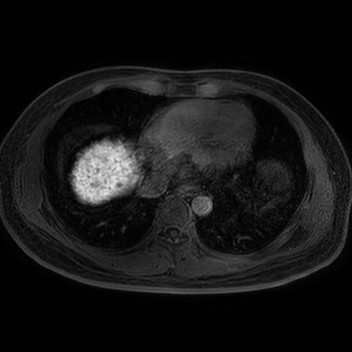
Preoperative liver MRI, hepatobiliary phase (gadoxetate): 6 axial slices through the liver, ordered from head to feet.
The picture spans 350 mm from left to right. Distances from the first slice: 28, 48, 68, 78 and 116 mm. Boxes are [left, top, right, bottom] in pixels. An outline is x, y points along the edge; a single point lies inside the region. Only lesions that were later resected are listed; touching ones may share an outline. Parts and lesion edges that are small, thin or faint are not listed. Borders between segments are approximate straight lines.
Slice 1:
Seen here: segments IV and VIII.
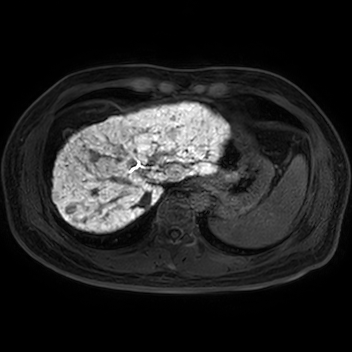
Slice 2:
Seen here: segments I, II, IV, VII and VIII.
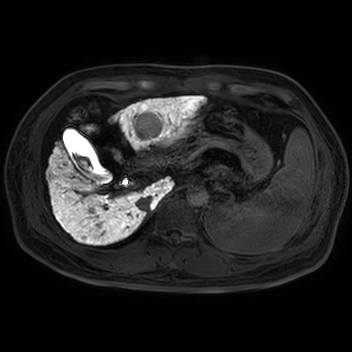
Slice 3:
Seen here: segments I, III, V and VI. Liver lesion at [134, 112, 162, 140], in segment III, 30 mm across on this slice, hypointense relative to the liver.
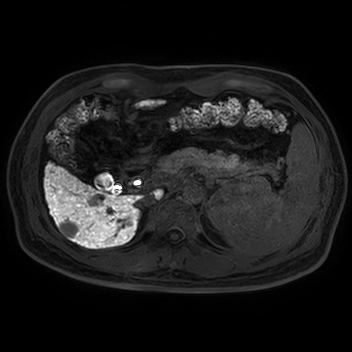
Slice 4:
Seen here: segments III, V and VI.
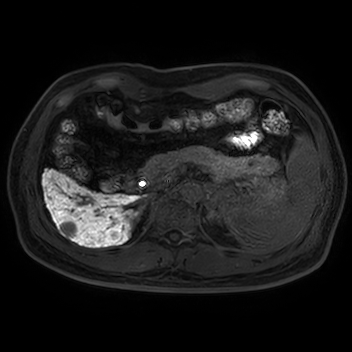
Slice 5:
Seen here: segments V and VI.
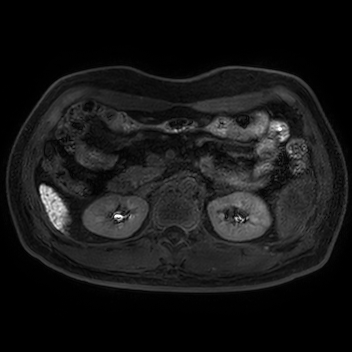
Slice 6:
Seen here: the liver.
Impression: liver lesion in segment III, up to 30 mm across; later resected. Pathology result on record: high-grade dysplastic nodules. Non-tumoral liver on pathology: fibrosis or cirrhosis.